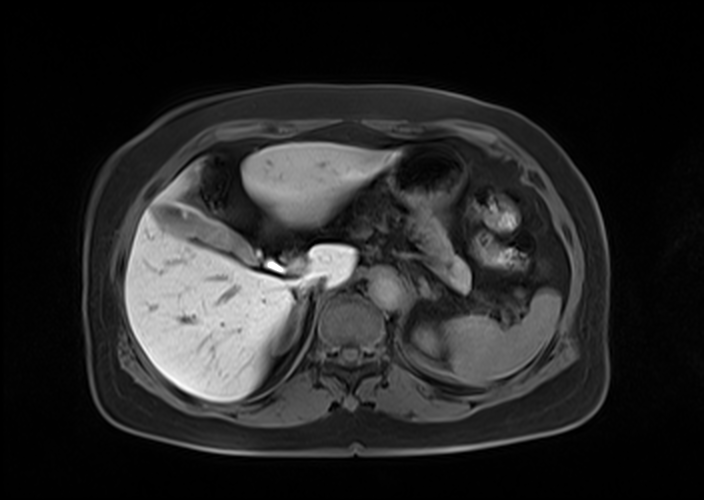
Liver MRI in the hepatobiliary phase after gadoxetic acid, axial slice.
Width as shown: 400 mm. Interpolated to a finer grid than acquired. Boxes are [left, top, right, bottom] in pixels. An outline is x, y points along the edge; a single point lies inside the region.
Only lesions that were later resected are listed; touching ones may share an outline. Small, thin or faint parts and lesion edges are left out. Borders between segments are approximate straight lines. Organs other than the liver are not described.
Segment I (caudate lobe) lies at [308, 244, 355, 285]. Segment III (left lateral section, inferior) lies at [242, 142, 395, 217]. Segment IV (left medial section): (179, 185). Segment V (right anterior section, inferior) lies at outline 144,214 149,214 164,232 176,238 225,256 252,272 285,282 291,299 140,345 128,317 124,284 134,236. Segment VI (right posterior section, inferior): outline 286,300 291,300 291,305 279,331 267,346 261,377 253,389 239,399 214,401 182,389 152,363 142,347.
No lesion that was later resected is cut by this slice.